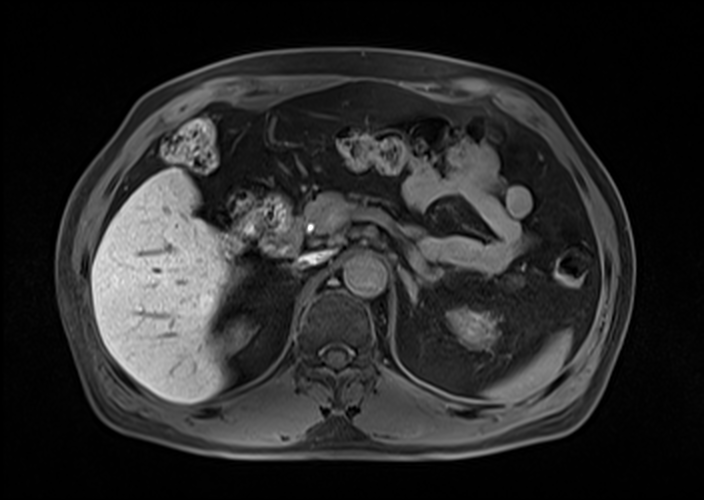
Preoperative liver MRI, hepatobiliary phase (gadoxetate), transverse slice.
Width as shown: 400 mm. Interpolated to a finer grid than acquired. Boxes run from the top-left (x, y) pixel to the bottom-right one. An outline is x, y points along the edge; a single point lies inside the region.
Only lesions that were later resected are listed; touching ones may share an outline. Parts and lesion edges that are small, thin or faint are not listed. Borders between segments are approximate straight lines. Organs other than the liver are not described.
{"Couinaud segment V": "(92, 168) to (229, 285)", "Couinaud segment VI": "(92, 286) to (221, 403)"}